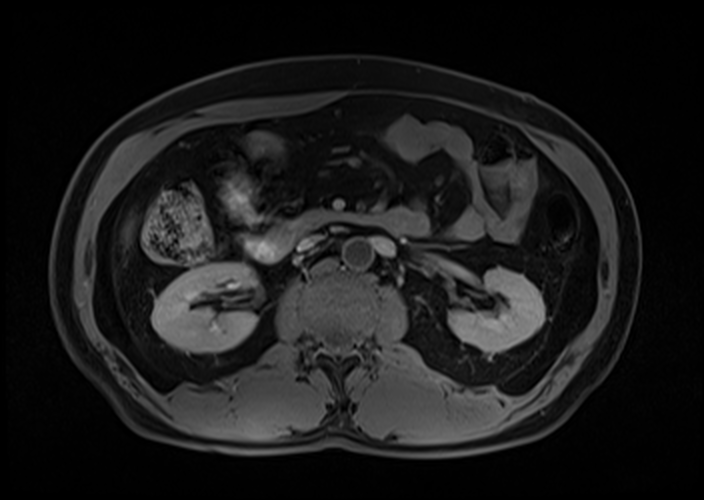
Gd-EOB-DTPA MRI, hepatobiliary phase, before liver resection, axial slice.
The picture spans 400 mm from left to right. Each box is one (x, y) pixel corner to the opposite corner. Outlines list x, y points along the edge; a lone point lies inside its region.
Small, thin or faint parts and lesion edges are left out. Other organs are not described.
The right paraspinal musculature lies at outline 268,370 291,370 302,382 316,370 325,374 331,386 331,401 321,421 311,431 292,431 277,437 214,433 192,427 172,413 174,400 182,396 225,394 240,382. The left paraspinal musculature is seen at outline 382,368 417,372 449,386 458,394 491,396 501,406 501,417 491,425 443,439 408,439 397,433 383,437 372,435 354,419 356,402 346,380 354,370 365,370 373,376.